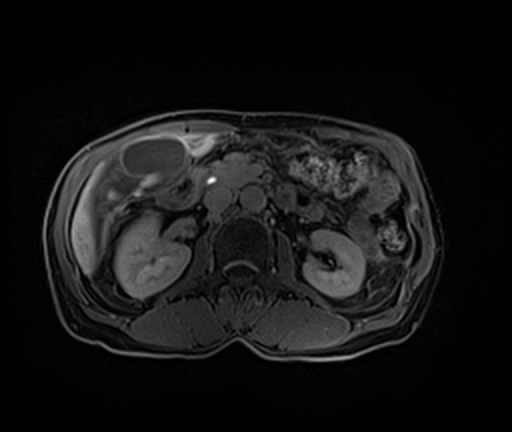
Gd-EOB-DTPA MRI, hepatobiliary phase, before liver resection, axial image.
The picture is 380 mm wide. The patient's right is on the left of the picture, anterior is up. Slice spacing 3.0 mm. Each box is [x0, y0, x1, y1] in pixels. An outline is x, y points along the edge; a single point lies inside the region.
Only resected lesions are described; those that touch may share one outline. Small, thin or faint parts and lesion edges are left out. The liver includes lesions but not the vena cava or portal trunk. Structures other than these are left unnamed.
The liver is seen at outline 104,162 103,175 91,186 89,192 93,265 91,271 86,273 74,245 74,224 86,184. Right back muscle group (paraspinal): outline 222,294 231,298 233,313 223,333 207,343 170,347 140,339 130,329 148,310 161,310 178,300 195,300 199,296 209,302 213,312. Left back muscle group (paraspinal): outline 252,296 263,298 272,308 278,300 283,300 339,314 349,322 349,333 343,339 317,349 284,349 277,343 266,345 250,335 256,324 250,325 246,319 246,300.